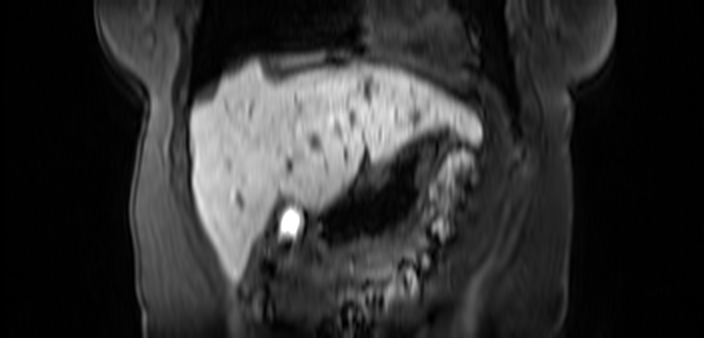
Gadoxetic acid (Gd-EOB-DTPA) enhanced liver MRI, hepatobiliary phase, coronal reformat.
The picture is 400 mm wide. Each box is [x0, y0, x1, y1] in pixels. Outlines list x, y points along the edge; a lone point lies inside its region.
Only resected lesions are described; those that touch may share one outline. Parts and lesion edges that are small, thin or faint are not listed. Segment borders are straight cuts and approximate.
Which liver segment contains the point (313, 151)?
Segment IV.
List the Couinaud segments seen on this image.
Segments II, III, IV, V and VIII.